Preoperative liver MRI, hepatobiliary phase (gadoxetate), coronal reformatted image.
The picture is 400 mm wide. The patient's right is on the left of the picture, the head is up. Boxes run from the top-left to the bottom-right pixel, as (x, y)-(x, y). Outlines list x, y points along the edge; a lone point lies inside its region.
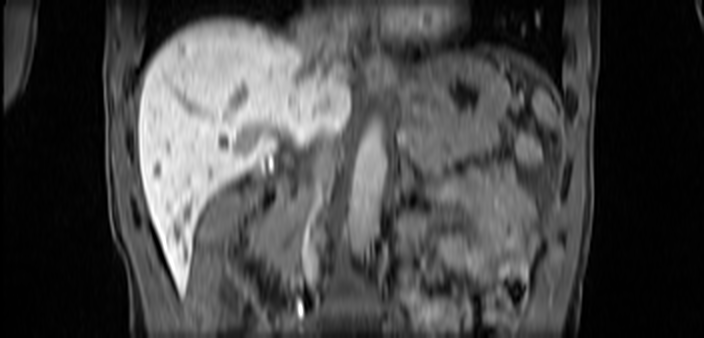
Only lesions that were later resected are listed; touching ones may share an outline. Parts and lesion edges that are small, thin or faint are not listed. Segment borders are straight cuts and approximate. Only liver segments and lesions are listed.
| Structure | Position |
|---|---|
| Couinaud segment I | outline (333, 69) (351, 85) (351, 109) (345, 130) (340, 136) (333, 136) (330, 142) (313, 142) (310, 136) (293, 136) (290, 117) (306, 85) (314, 85) (317, 79) (324, 79) |
| Couinaud segment V | outline (141, 116) (289, 117) (243, 128) (270, 137) (275, 143) (273, 151) (211, 196) (199, 212) (190, 258) (186, 242) (160, 237) (156, 230) (174, 223) (164, 210) (150, 210) (144, 194) (138, 146) |
| Couinaud segment VI | outline (160, 238) (174, 238) (177, 243) (187, 244) (185, 252) (189, 259) (189, 278) (186, 290) (178, 289) (168, 260) (164, 257) |
| Couinaud segment VIII | outline (207, 16) (242, 16) (245, 21) (256, 21) (265, 32) (295, 43) (301, 61) (297, 70) (299, 83) (289, 96) (293, 101) (290, 116) (139, 116) (148, 64) (177, 32) (182, 32) (191, 21) (204, 21) |
No resected lesion lies on this slice.